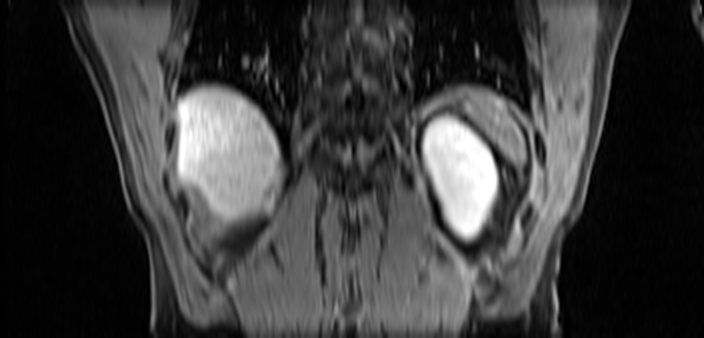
Liver MRI in the hepatobiliary phase after gadoxetic acid, coronal reformatted image.
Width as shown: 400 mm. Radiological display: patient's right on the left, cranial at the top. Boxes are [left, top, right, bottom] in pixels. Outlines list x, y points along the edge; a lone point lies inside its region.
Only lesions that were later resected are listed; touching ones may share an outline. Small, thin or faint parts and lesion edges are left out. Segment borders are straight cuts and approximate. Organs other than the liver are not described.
Segment VI (right posterior section, inferior) lies at outline 275,147 275,178 259,204 250,210 241,210 238,216 217,216 208,196 191,179 183,179 178,167 180,148. Segment VII (right posterior section, superior) is seen at outline 210,85 217,85 219,90 232,90 249,106 254,106 273,133 275,146 180,147 182,101 193,90 208,90.
This slice passes through no resected lesion.